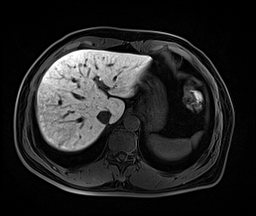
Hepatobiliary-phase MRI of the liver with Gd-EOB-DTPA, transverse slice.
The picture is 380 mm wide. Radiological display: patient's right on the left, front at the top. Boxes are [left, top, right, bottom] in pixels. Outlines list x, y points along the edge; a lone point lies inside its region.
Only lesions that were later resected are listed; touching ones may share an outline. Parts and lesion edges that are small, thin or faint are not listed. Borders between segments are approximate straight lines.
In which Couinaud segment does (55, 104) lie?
Segment 8.
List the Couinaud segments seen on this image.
Segments 1, 2, 4, 7 and 8.
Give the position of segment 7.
Outline 91,117 96,117 96,118 104,125 104,127 92,142 76,150 60,149 50,144 44,137 40,128 42,126 69,122.
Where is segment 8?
Outline 44,76 69,90 77,96 85,99 103,109 101,110 96,116 40,126 37,117 37,92.